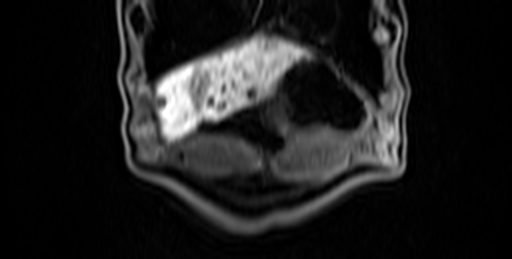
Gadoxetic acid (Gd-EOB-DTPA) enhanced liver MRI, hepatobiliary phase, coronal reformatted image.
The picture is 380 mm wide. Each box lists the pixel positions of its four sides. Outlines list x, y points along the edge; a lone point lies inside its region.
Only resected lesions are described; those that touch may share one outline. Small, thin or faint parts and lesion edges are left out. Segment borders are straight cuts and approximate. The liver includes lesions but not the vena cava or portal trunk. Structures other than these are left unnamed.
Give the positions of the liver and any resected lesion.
Liver: outline (245, 36) (290, 36) (309, 47) (302, 60) (294, 60) (281, 79) (273, 82) (271, 87) (277, 91) (263, 104) (243, 108) (225, 120) (197, 120) (174, 141) (159, 133) (154, 116) (158, 102) (150, 99) (160, 91) (158, 82) (176, 73) (184, 61) (212, 57) (216, 49) (238, 45).
No lesion that was later resected is cut by this slice.